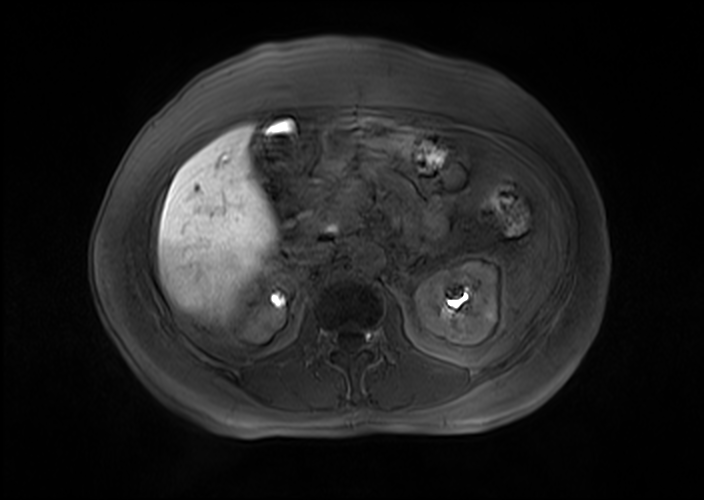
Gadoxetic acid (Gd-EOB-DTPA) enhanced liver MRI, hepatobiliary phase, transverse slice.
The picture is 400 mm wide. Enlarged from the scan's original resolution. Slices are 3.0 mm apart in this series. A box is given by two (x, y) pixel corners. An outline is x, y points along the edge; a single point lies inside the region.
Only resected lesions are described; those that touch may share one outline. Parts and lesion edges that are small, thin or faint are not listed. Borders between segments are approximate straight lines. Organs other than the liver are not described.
Segment V (right anterior section, inferior): outline (244, 126) (251, 130) (245, 140) (245, 167) (267, 200) (273, 220) (275, 235) (267, 247) (160, 213) (166, 190) (176, 172) (214, 138). Segment VI (right posterior section, inferior) occupies outline (160, 214) (265, 249) (253, 269) (229, 290) (217, 307) (192, 311) (168, 295) (160, 277) (156, 257).
This slice passes through no resected lesion.